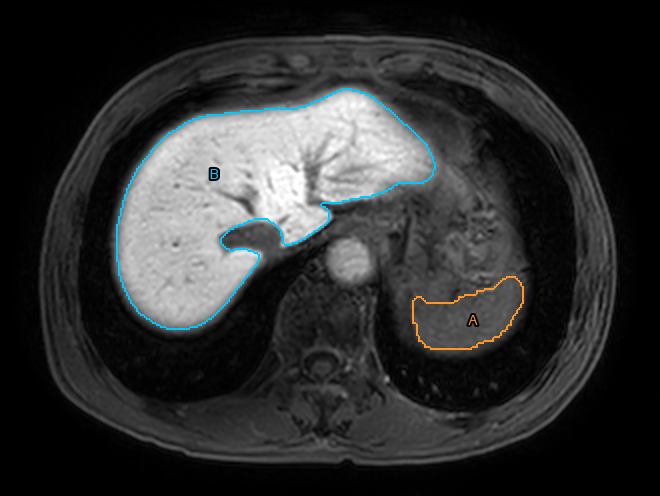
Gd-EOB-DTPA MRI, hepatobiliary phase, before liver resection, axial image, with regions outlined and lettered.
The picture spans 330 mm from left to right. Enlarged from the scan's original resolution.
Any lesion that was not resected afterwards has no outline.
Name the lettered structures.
A: spleen
B: liver